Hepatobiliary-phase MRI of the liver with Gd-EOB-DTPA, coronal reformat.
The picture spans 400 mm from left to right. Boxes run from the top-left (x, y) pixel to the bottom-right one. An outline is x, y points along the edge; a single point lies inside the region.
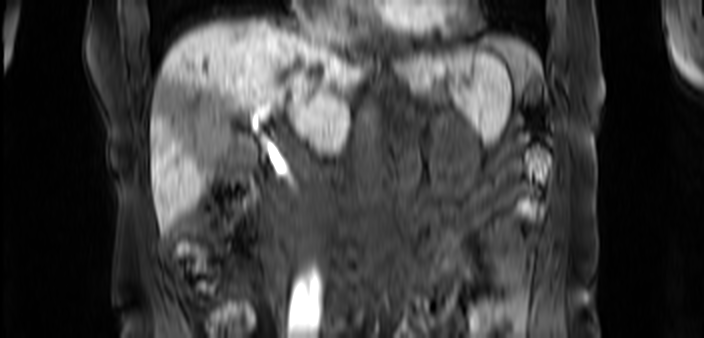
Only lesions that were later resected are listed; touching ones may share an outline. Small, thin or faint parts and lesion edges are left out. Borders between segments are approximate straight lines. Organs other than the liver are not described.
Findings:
- S1: (321, 116)
- S2: (328, 70) and (478, 81)
- S3: (489, 123)
- S4: (300, 56)
- S5: (181, 156)
- S8: (223, 69)